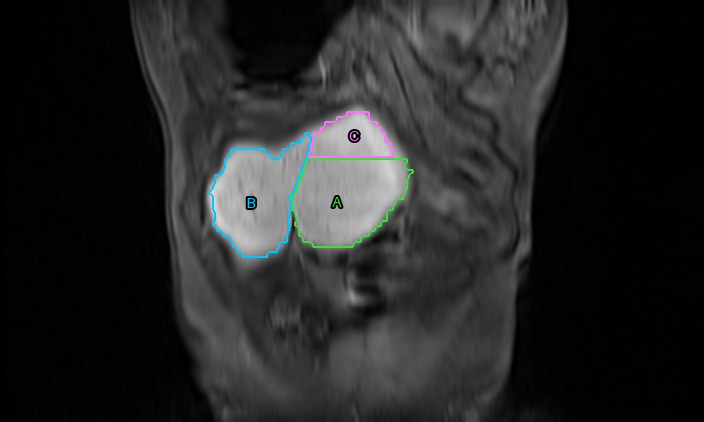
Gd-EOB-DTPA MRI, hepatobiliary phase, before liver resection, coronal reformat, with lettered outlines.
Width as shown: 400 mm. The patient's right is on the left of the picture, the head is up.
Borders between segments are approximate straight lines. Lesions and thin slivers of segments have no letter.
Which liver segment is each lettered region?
A: segment III
B: segment IV
C: segment II